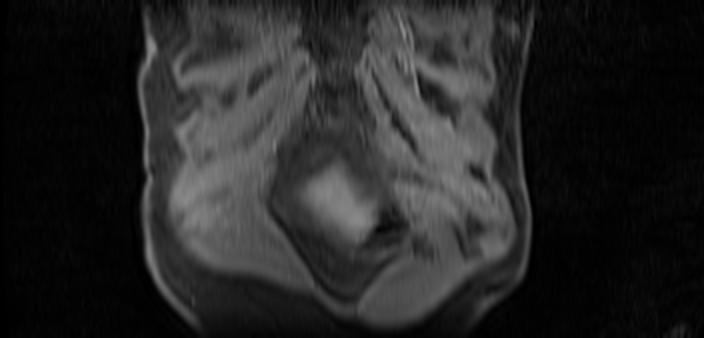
Hepatobiliary-phase MRI of the liver with Gd-EOB-DTPA, coronal reconstruction from the axial series.
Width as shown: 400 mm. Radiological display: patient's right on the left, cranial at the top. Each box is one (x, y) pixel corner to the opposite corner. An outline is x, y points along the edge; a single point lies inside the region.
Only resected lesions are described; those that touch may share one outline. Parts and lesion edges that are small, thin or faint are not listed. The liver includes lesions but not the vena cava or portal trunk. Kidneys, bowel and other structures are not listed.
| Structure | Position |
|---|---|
| liver | outline 329,169 335,174 350,174 353,183 359,186 353,199 377,207 373,217 375,225 360,242 356,237 333,237 332,233 340,228 323,226 326,217 312,209 312,196 300,194 306,188 304,180 326,180 |
This slice passes through no resected lesion.